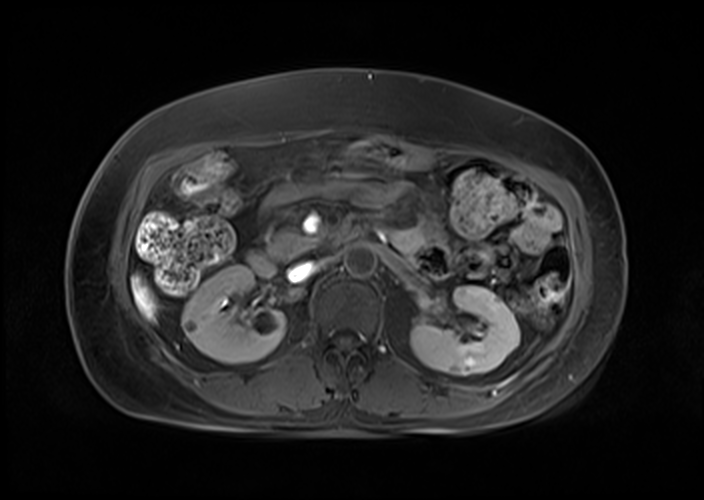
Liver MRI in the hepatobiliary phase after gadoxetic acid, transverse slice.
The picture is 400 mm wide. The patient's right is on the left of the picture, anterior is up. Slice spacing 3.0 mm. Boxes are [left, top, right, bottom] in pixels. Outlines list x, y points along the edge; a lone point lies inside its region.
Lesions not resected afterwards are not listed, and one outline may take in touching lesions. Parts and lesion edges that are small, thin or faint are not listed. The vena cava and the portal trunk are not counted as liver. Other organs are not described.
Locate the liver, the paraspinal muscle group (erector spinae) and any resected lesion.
The liver is seen at [130, 274, 157, 325]. The right paraspinal muscle group (erector spinae) lies at [206, 356, 335, 411]. The left paraspinal muscle group (erector spinae) is seen at [350, 362, 485, 415].
This slice passes through no resected lesion.